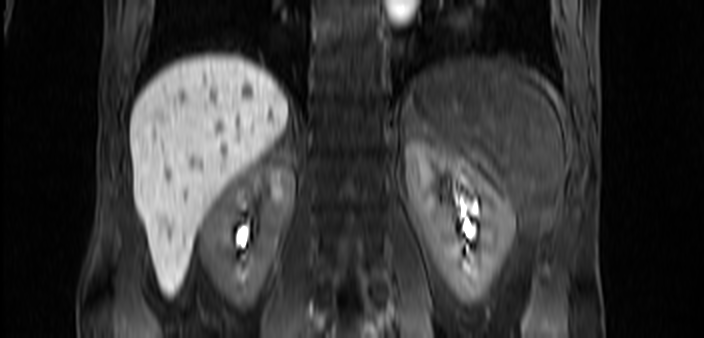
Hepatobiliary-phase MRI of the liver with Gd-EOB-DTPA, coronal reconstruction from the axial series.
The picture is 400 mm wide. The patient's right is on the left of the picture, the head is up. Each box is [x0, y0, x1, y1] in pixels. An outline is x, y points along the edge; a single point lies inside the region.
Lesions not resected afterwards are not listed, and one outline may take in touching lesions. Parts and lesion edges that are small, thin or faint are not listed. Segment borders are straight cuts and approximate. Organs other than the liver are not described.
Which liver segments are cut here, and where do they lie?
Segment 6 occupies outline 130,137 275,138 252,163 239,168 234,179 227,180 199,217 193,246 189,249 189,262 174,295 164,294 150,252 148,233 134,204 134,159. Segment 7 lies at outline 193,53 240,53 243,58 258,63 261,69 268,69 285,101 285,130 279,131 276,137 130,136 128,122 132,120 132,107 140,98 144,85 169,63 190,58.